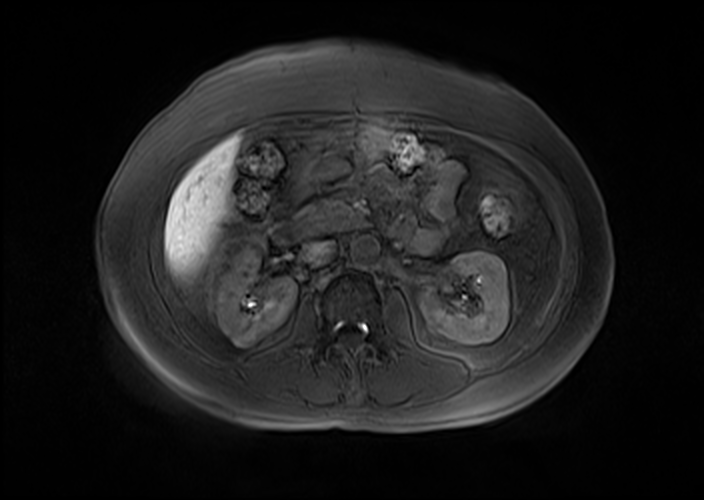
Gadoxetic acid (Gd-EOB-DTPA) enhanced liver MRI, hepatobiliary phase, axial slice.
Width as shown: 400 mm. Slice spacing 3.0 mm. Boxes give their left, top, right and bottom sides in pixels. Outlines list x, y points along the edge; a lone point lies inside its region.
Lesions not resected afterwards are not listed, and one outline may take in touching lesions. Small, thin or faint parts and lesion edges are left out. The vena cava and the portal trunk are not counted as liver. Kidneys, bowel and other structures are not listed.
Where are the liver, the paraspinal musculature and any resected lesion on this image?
Liver: outline (232, 136) (237, 136) (239, 143) (229, 174) (225, 215) (203, 255) (189, 271) (176, 273) (168, 265) (162, 245) (170, 196) (194, 164) (222, 140). Right paraspinal musculature: (292, 380). The left paraspinal musculature lies at (408, 377).
No resected lesion lies on this slice.